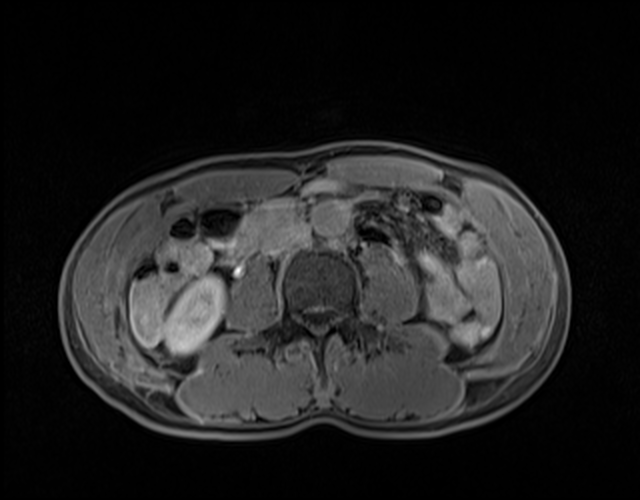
Preoperative liver MRI, hepatobiliary phase (gadoxetate), axial image.
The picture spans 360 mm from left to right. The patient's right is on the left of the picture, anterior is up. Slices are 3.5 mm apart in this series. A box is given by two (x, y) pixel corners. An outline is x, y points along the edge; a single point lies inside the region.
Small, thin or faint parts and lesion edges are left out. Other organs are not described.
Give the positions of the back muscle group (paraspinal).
The right back muscle group (paraspinal) is seen at outline (286, 354) (309, 356) (313, 368) (311, 379) (303, 386) (307, 403) (289, 415) (210, 419) (190, 413) (180, 403) (182, 386) (198, 372) (217, 370) (228, 360) (257, 356) (275, 362). Left back muscle group (paraspinal): outline (336, 352) (363, 356) (366, 362) (391, 352) (445, 366) (459, 380) (459, 395) (453, 405) (439, 413) (418, 413) (411, 409) (391, 413) (354, 411) (342, 405) (340, 396) (344, 390) (336, 387) (328, 377) (330, 358).